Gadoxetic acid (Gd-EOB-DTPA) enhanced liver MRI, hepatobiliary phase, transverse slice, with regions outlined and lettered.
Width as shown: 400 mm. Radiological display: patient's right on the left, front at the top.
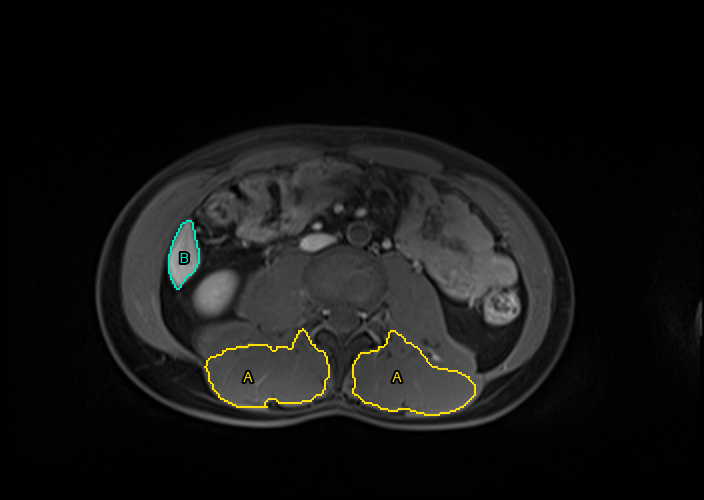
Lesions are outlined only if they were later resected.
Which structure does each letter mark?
A: paraspinal muscle group
B: liver